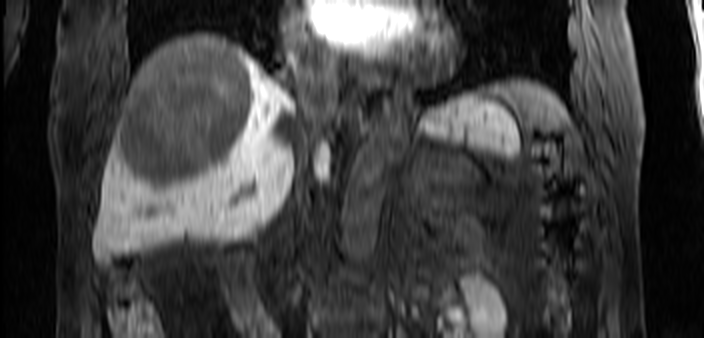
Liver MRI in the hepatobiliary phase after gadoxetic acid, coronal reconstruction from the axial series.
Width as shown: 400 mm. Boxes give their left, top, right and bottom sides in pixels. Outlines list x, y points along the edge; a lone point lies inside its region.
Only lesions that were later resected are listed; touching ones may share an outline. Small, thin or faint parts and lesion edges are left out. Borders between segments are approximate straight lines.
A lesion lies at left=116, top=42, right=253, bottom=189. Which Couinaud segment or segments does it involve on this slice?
Segment VIII.
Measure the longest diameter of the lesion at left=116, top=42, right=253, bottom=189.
About 93 mm.
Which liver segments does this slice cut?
Segments I, II, V and VIII.
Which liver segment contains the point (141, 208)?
Segment V.
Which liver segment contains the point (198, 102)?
Segment VIII.
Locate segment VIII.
Outline (179, 32) (220, 32) (223, 37) (240, 42) (247, 56) (261, 64) (259, 77) (284, 95) (289, 107) (279, 122) (289, 138) (289, 168) (106, 168) (134, 75) (150, 48) (157, 42) (168, 42).
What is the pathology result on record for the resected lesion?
Hepatocellular carcinoma.